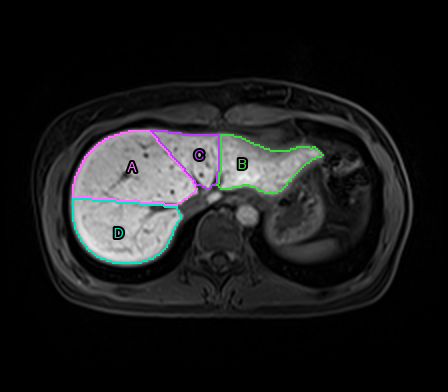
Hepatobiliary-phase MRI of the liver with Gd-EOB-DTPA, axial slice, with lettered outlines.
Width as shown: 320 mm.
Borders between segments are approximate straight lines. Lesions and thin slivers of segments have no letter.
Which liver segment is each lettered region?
A: segment VIII (right anterior section, superior)
B: segment II (left lateral section, superior)
C: segment IV (left medial section)
D: segment VII (right posterior section, superior)